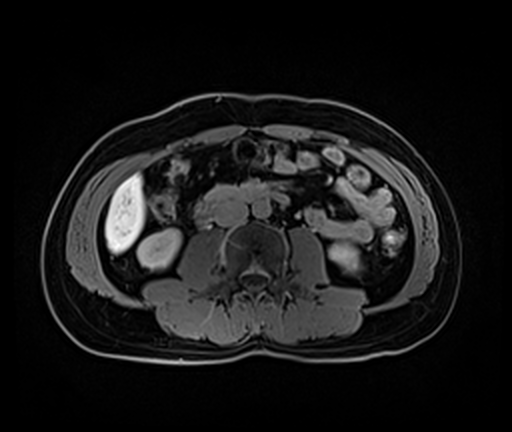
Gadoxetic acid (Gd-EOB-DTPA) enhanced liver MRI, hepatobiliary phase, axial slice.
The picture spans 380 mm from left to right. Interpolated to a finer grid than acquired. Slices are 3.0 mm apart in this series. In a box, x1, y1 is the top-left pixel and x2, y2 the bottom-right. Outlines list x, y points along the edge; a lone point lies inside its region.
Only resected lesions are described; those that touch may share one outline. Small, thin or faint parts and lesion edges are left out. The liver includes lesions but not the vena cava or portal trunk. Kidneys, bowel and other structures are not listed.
The liver lies at outline 132,176 137,176 141,182 141,227 135,239 125,249 114,251 110,249 106,237 108,212 116,190. The right paraspinal musculature lies at outline 194,298 211,300 221,304 224,310 234,298 242,302 249,300 253,323 229,345 214,343 207,337 178,337 158,323 156,308 160,304. Left paraspinal musculature: outline 296,300 355,310 361,314 361,323 347,335 278,343 264,333 264,322 256,317 256,304 273,304 283,314 286,306.